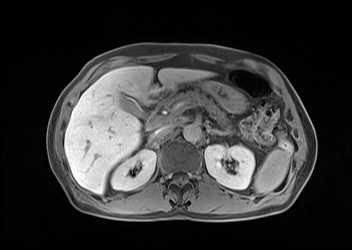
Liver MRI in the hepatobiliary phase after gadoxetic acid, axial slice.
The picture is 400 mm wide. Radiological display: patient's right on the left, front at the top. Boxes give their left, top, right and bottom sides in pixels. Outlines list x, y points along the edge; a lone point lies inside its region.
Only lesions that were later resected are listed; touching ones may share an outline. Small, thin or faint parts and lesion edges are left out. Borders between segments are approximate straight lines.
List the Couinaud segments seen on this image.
Segments III, IV, V and VI.
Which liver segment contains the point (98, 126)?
Segment V (right anterior section, inferior).
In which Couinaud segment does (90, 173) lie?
Segment VI (right posterior section, inferior).
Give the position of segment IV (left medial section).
Outline (137, 66) (146, 66) (152, 69) (152, 77) (149, 83) (150, 92) (146, 100) (139, 99) (125, 92) (121, 92) (118, 96) (96, 82) (102, 76) (113, 70).
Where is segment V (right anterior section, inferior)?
Outline (95, 83) (99, 84) (119, 97) (119, 106) (121, 109) (137, 119) (141, 126) (140, 142) (137, 145) (69, 162) (65, 149) (65, 137) (72, 112) (81, 96).